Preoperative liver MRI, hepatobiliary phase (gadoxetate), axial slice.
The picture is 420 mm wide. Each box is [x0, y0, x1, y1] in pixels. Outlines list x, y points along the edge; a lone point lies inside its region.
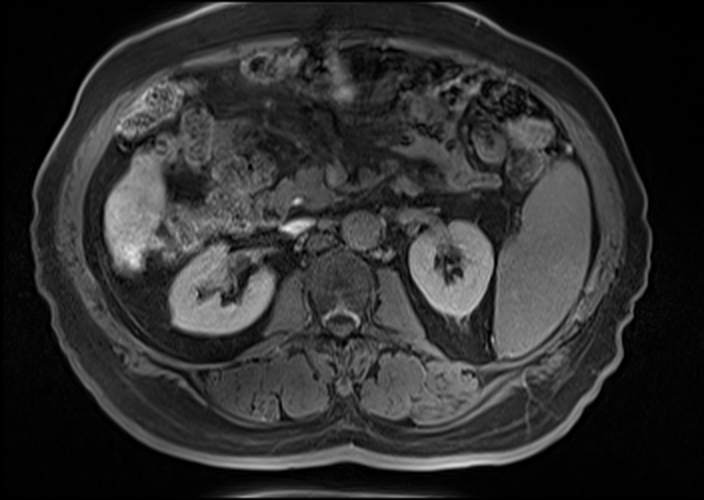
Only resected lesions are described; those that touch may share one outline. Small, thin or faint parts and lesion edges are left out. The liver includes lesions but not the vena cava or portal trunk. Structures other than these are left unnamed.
Findings:
- Liver: outline 142,158 163,180 165,197 157,219 143,238 141,267 122,269 104,237 104,212 112,188
- Spleen: outline 556,164 575,166 583,178 587,196 583,271 577,276 565,309 547,331 523,349 508,351 498,341 500,268 504,254 522,233 522,210 532,190
- Right paraspinal muscle group: outline 308,352 319,352 329,358 335,372 327,386 327,403 319,413 297,417 280,415 273,421 254,419 218,401 208,383 212,374 234,366 250,362 267,364 280,356 305,358
- Left paraspinal muscle group: outline 356,354 371,354 376,360 384,356 405,356 424,366 455,366 477,380 479,397 461,413 439,423 416,423 409,417 396,419 378,415 362,405 362,384 354,373
This slice passes through no resected lesion.